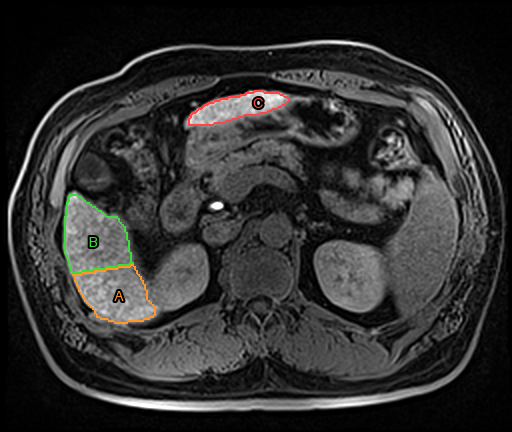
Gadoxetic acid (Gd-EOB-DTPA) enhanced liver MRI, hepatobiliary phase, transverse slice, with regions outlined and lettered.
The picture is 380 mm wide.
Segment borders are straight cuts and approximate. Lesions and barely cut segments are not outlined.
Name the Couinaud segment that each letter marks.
A: segment VI
B: segment V
C: segment III